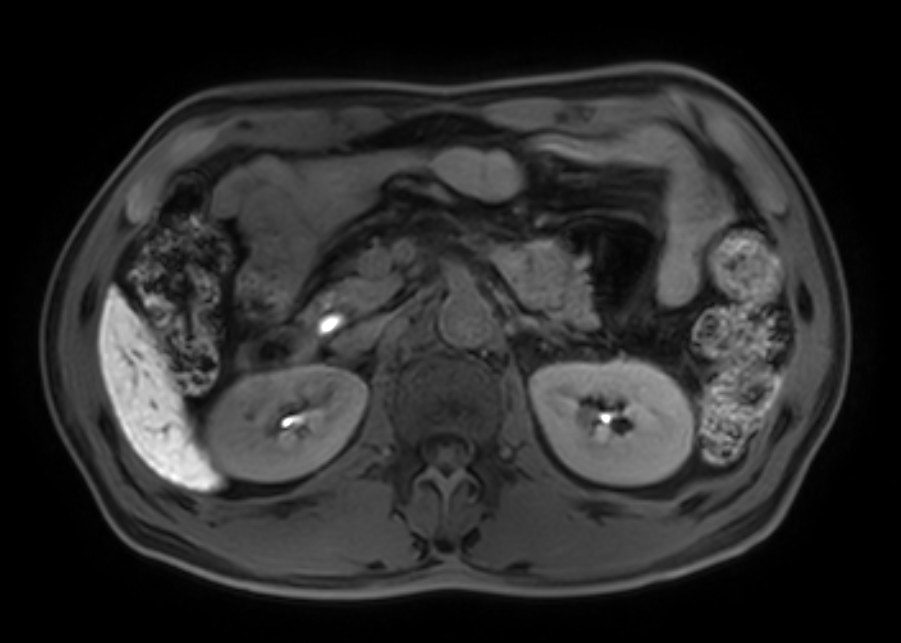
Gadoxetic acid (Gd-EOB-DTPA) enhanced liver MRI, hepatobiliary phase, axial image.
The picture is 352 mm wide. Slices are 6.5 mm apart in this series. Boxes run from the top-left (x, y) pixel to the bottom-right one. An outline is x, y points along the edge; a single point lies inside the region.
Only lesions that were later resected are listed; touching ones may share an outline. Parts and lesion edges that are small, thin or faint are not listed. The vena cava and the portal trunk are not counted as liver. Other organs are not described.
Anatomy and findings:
- Liver: outline 111,293 117,294 135,316 159,358 165,381 178,399 189,439 215,476 211,486 194,488 165,477 142,458 128,439 104,377 99,351 100,324
- Right back muscle group (paraspinal): (215, 483) to (442, 570)
- Left back muscle group (paraspinal): (455, 484) to (679, 570)